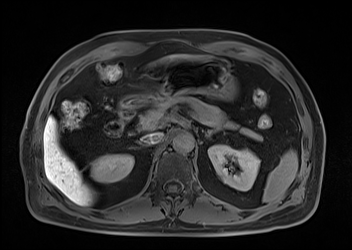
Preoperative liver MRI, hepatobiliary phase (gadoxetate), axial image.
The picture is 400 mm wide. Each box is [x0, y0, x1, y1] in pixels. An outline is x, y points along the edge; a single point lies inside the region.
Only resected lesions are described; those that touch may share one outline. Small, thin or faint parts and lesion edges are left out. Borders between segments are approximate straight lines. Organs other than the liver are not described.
Segment V: outline 50,116 54,117 55,119 59,149 65,154 66,154 69,157 44,159 43,133 44,132 45,124 47,122 47,119. Segment VI is seen at outline 67,158 70,158 73,166 83,178 84,184 89,186 95,193 96,199 92,205 82,206 73,202 57,187 49,182 46,177 44,160.
This slice passes through no resected lesion.